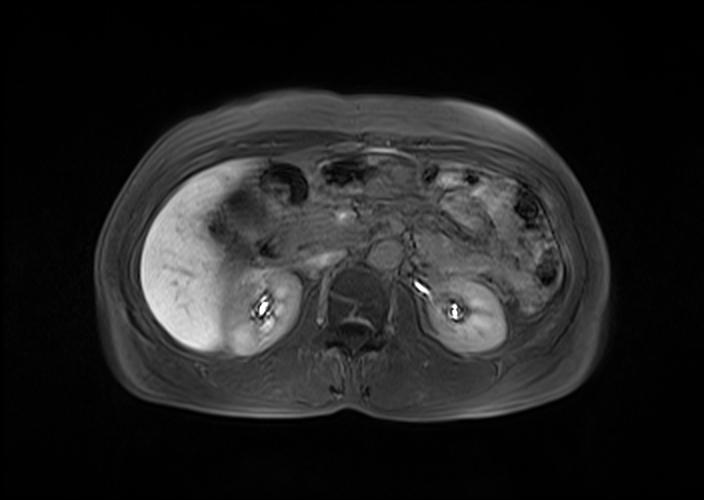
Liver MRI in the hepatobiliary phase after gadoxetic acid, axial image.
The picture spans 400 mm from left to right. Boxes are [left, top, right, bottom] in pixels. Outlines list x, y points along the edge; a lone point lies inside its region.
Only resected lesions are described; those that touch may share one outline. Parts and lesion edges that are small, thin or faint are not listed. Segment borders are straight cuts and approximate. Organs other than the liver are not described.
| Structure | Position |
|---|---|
| Couinaud segment IV | outline 236,162 241,162 243,164 243,171 229,187 226,187 222,183 222,180 216,175 214,168 219,168 220,166 225,166 226,164 235,164 |
| Couinaud segment V | outline 210,170 227,188 205,216 205,235 213,244 217,258 215,271 144,271 146,242 156,220 186,184 |
| Couinaud segment VI | outline 144,272 217,272 219,337 215,347 192,347 176,339 162,325 148,305 142,287 |
This slice passes through no resected lesion.